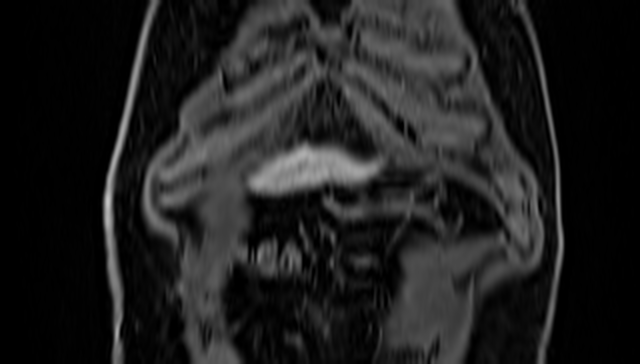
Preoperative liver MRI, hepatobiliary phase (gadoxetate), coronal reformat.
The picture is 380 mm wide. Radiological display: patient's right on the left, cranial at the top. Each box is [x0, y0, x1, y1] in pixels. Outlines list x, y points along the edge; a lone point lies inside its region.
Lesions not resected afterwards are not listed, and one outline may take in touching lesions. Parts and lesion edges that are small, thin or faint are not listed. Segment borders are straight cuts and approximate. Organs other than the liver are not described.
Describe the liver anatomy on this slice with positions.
S2 occupies outline 296,147 327,147 329,152 342,152 355,162 370,162 371,165 360,181 250,181 267,162 286,157. S3 lies at outline 250,182 317,182 317,185 301,186 298,191 255,191.